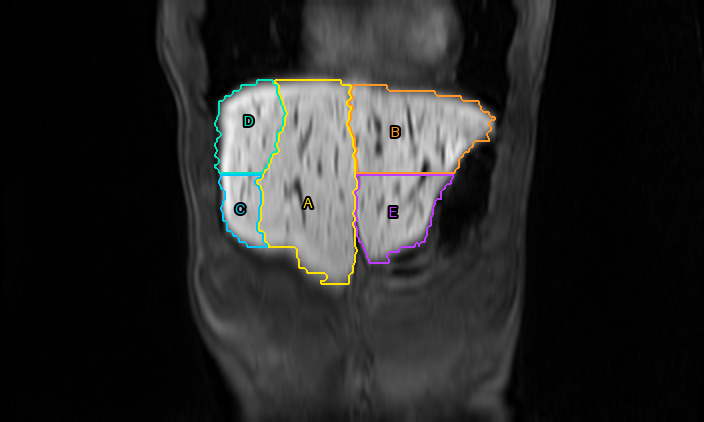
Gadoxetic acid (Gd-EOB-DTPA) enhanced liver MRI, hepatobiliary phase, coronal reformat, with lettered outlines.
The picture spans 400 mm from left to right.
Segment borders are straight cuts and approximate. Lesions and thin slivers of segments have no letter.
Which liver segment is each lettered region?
A: S4
B: S2
C: S5
D: S8
E: S3